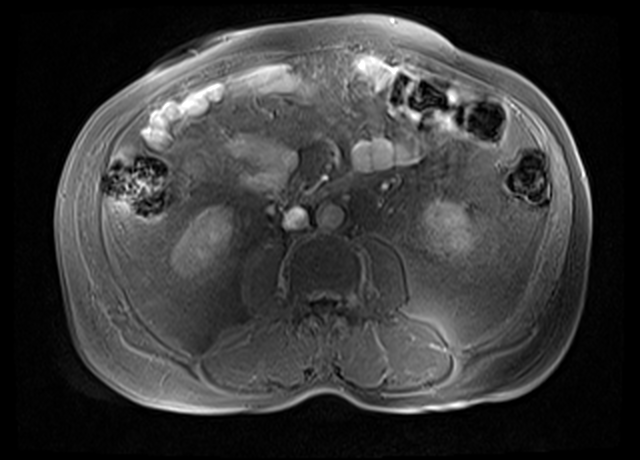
Hepatobiliary-phase MRI of the liver with Gd-EOB-DTPA, transverse slice.
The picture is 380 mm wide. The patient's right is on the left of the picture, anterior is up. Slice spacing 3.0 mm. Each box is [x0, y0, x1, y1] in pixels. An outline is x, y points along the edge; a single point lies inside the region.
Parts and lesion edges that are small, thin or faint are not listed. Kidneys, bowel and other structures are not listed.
The right paraspinal muscle group (erector spinae) lies at [198, 330, 313, 395]. Left paraspinal muscle group (erector spinae): [334, 320, 449, 393].